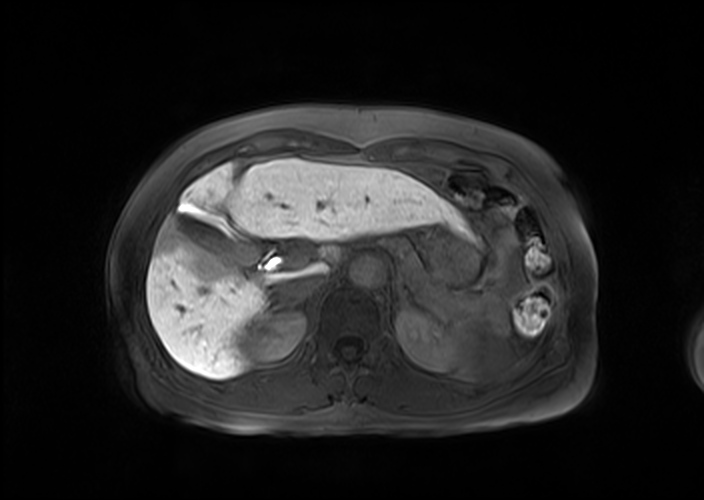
Hepatobiliary-phase MRI of the liver with Gd-EOB-DTPA, transverse slice.
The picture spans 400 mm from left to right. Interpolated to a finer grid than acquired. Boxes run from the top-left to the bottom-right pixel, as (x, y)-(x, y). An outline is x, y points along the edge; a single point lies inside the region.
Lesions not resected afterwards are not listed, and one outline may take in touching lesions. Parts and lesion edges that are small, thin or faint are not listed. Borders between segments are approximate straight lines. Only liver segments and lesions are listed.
Segment III (left lateral section, inferior) is seen at (281, 198). Segment IV (left medial section): (215, 186). Segment V (right anterior section, inferior) lies at (179, 272). Segment VI (right posterior section, inferior) lies at (201, 335).
No resected lesion lies on this slice.